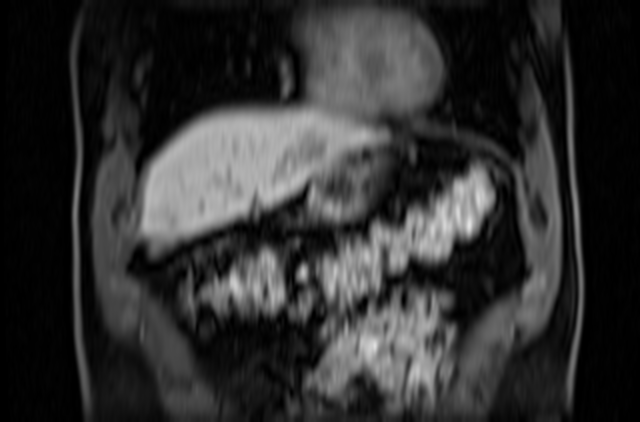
Liver MRI in the hepatobiliary phase after gadoxetic acid, coronal reformat.
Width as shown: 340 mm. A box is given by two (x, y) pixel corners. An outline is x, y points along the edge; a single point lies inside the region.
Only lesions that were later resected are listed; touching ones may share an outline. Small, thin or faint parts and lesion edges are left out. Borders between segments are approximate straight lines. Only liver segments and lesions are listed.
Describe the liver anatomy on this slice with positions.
Segment II (left lateral section, superior): outline (305, 106) (336, 112) (339, 119) (354, 119) (357, 125) (374, 125) (381, 136) (376, 144) (357, 144) (354, 151) (343, 151) (334, 164) (327, 164) (322, 184) (316, 170) (266, 170) (282, 136) (286, 113) (302, 112). Segment III (left lateral section, inferior) lies at (258, 171)-(321, 203). Segment IV (left medial section) is seen at (144, 112)-(285, 236). The lesion is seen at (284, 132)-(327, 190), in segment II, longest diameter 34 mm here.